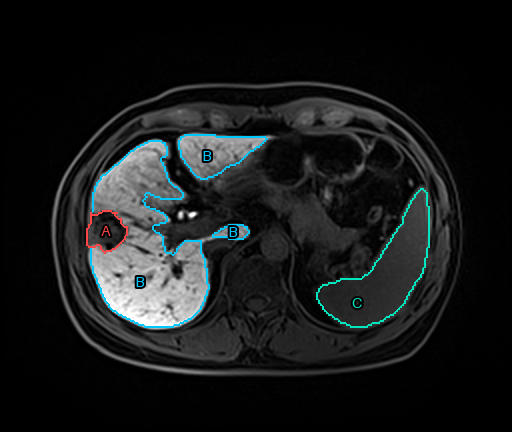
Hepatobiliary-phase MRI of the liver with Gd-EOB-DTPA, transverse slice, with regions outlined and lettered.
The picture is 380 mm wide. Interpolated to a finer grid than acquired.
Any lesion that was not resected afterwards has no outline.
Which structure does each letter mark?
A: liver lesion (later resected)
B: liver
C: spleen